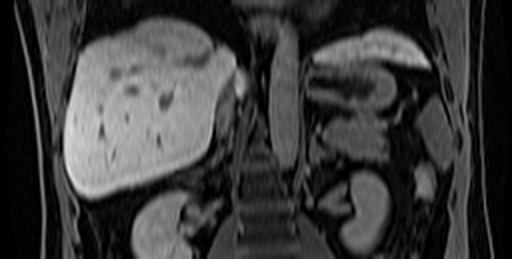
Liver MRI in the hepatobiliary phase after gadoxetic acid, coronal reformatted image.
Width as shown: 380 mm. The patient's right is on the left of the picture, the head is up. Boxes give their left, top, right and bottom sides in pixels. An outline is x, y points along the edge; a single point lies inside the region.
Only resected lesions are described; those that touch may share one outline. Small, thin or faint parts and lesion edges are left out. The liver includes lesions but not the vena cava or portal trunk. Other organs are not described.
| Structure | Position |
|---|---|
| liver | left=64, top=20, right=247, bottom=197 and left=310, top=28, right=429, bottom=68 |
| spleen | left=416, top=97, right=451, bottom=165 |